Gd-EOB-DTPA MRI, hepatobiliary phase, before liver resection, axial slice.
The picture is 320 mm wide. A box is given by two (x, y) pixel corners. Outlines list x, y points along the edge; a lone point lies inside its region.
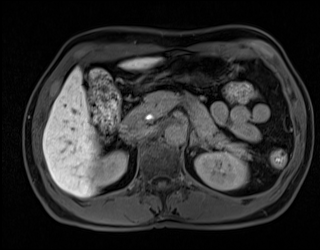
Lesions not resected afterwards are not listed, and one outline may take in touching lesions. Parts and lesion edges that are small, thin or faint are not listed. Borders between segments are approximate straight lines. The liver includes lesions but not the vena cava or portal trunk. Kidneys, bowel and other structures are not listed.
The liver occupies (42, 67)-(99, 198) and (118, 55)-(164, 69). The right paraspinal muscle group occupies (85, 195)-(161, 224). The left paraspinal muscle group is seen at (167, 192)-(251, 222).